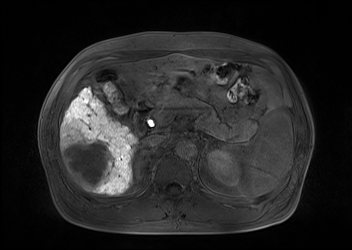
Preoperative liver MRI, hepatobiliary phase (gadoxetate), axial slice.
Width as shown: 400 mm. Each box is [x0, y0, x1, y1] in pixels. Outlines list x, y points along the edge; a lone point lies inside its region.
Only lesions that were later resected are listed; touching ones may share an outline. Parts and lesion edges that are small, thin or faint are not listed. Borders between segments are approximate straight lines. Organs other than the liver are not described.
Segment V (right anterior section, inferior) is seen at [60, 86, 138, 145]. Segment VI (right posterior section, inferior): [61, 146, 132, 194]. Hepatic lesion: [63, 141, 110, 187], located in segment VI, measuring 57 mm on this slice, darker than the surrounding parenchyma.